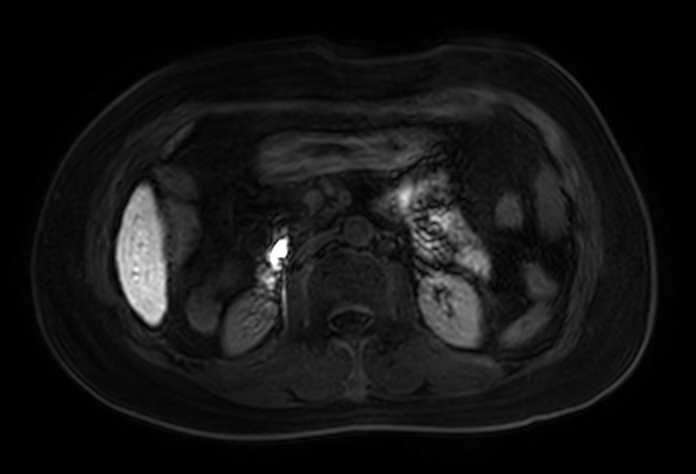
Gadoxetic acid (Gd-EOB-DTPA) enhanced liver MRI, hepatobiliary phase, axial slice.
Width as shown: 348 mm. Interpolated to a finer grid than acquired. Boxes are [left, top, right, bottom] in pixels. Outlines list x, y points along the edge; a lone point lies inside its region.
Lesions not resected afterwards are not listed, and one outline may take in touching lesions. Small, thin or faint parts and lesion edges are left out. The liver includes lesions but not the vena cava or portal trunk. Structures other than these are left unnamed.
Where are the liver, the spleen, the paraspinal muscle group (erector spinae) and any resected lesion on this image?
The liver is seen at [118, 184, 165, 321]. The spleen lies at [538, 170, 567, 233]. The right paraspinal muscle group (erector spinae) occupies [218, 340, 347, 399]. The left paraspinal muscle group (erector spinae) lies at [366, 340, 495, 397].